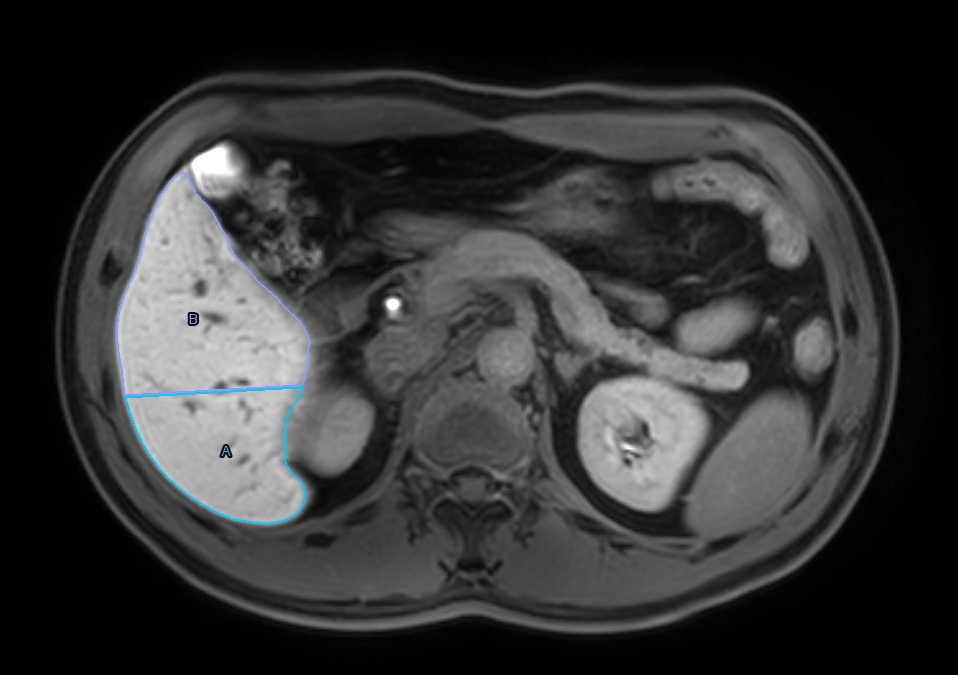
Hepatobiliary-phase MRI of the liver with Gd-EOB-DTPA, axial slice, with regions outlined and lettered.
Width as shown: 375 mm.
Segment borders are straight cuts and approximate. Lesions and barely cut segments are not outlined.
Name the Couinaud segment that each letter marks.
A: segment VI
B: segment V